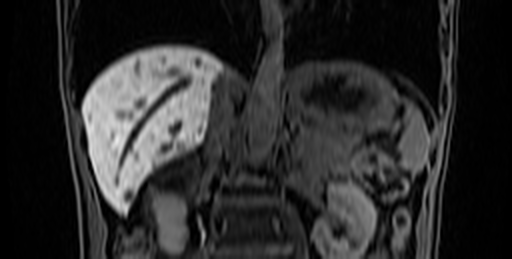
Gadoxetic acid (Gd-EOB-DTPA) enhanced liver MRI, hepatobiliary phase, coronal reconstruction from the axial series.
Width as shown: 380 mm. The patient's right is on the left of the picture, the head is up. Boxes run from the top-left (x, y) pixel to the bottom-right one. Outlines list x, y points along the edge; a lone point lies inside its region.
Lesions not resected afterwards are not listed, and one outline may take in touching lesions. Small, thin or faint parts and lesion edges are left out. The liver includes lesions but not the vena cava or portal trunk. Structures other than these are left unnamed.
On this slice:
- Liver: (84, 45) to (221, 213)
- Spleen: (402, 113) to (427, 169)